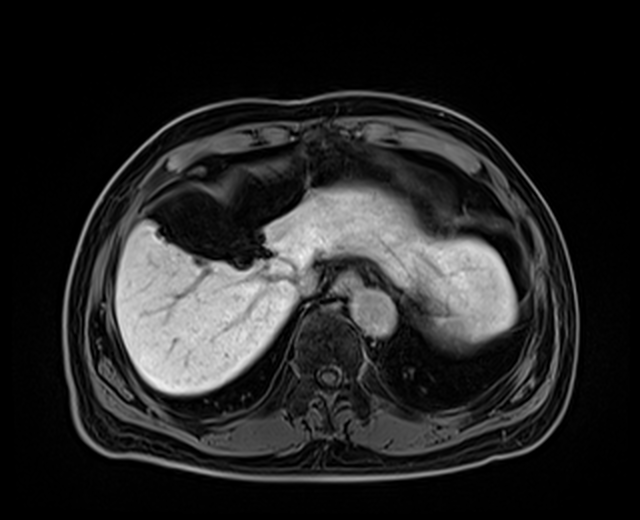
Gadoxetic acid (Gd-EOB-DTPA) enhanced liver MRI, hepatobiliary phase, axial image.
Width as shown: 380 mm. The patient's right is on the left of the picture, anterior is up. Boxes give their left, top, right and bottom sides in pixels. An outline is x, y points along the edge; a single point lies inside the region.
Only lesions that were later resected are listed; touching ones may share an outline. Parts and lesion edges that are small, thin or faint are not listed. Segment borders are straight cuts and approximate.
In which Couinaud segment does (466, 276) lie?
Segment II (left lateral section, superior).
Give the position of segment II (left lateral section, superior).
Outline (332, 188) (377, 190) (403, 204) (417, 229) (430, 240) (475, 240) (493, 250) (513, 290) (515, 313) (511, 323) (491, 335) (474, 337) (449, 307) (434, 303) (417, 289) (400, 285) (373, 257) (361, 253) (318, 255) (306, 200).
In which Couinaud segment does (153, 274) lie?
Segment VIII (right anterior section, superior).
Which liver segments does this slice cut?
Segments II, IV, VII and VIII.
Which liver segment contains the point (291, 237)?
Segment IV (left medial section).